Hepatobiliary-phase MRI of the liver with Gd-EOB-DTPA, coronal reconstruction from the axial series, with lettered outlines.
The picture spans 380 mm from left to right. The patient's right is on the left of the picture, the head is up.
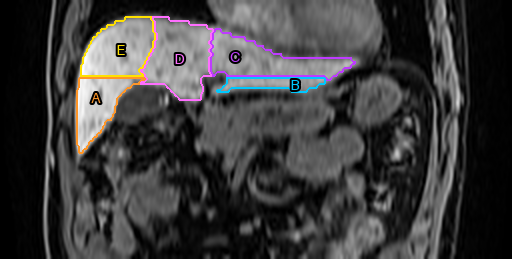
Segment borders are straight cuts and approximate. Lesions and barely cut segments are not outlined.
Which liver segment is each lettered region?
A: segment V
B: segment III
C: segment II
D: segment IV
E: segment VIII